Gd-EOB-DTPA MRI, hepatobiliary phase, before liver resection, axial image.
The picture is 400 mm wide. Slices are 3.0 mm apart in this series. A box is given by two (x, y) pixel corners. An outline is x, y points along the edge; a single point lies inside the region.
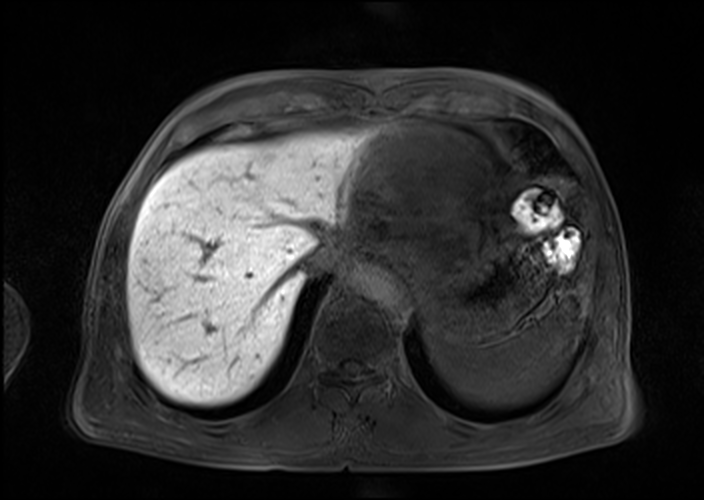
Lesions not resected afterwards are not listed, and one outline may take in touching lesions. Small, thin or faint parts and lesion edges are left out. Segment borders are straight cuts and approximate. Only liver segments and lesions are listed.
S2 lies at (406, 187). S4 lies at (273, 182). S7 lies at (209, 346). S8 lies at (185, 237). The liver lesion lies at (348, 122)-(491, 257), located in S2, longest diameter 86 mm here, darker than the surrounding parenchyma.